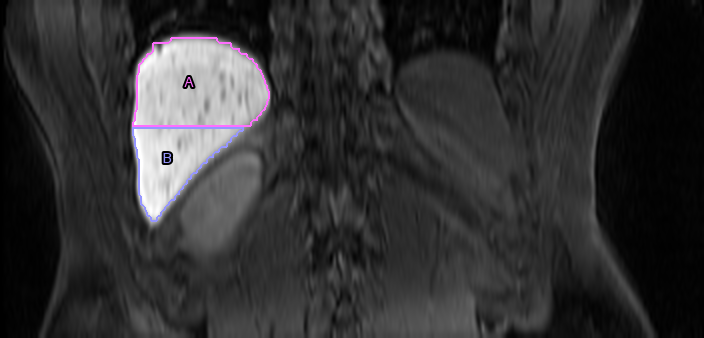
Liver MRI in the hepatobiliary phase after gadoxetic acid, coronal reformatted image, with lettered outlines.
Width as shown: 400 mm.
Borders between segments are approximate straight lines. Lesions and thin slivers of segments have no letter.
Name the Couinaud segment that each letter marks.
A: Couinaud segment VII
B: Couinaud segment VI